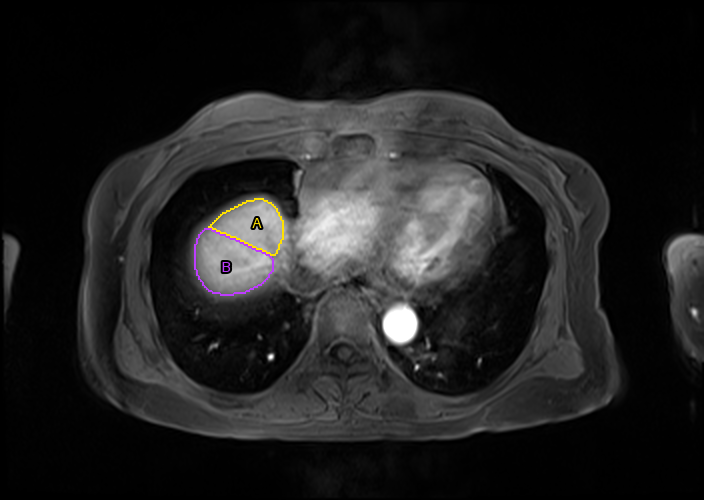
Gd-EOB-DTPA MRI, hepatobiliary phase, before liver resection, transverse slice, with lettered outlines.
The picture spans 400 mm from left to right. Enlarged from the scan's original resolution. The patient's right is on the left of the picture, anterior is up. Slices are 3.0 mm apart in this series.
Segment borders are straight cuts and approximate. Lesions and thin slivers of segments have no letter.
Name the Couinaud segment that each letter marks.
A: segment IV
B: segment VIII